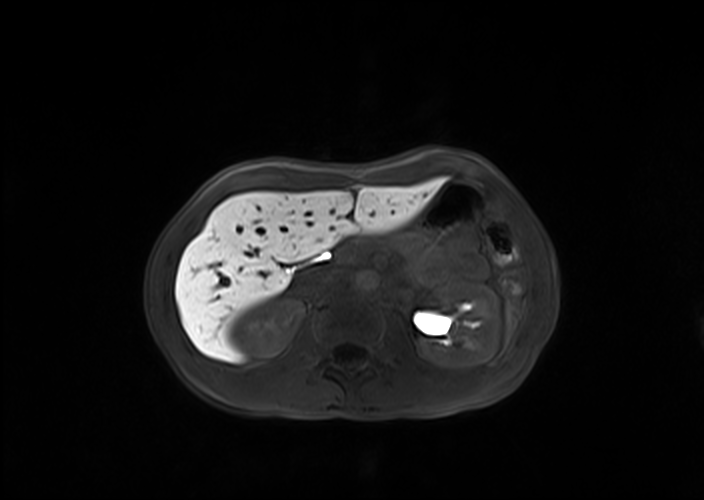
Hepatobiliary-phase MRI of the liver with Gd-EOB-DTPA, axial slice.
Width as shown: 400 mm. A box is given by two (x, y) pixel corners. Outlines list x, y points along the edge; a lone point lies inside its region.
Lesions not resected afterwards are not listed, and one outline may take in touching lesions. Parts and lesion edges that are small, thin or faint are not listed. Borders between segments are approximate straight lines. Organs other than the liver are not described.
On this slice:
- Segment III (left lateral section, inferior): (379, 210)
- Segment IV (left medial section): (311, 221)
- Segment V (right anterior section, inferior): (240, 240)
- Segment VI (right posterior section, inferior): (208, 305)
No lesion that was later resected is cut by this slice.